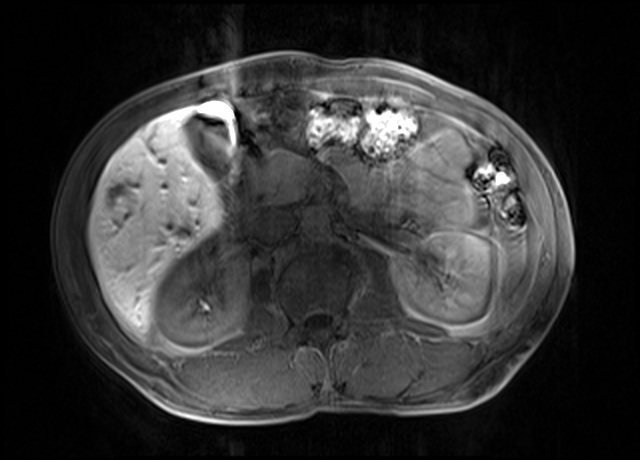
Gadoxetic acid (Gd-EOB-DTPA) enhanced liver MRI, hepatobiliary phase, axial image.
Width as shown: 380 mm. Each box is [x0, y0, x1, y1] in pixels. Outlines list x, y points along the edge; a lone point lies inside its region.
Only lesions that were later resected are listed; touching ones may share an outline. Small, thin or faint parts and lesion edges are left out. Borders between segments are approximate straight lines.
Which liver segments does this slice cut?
Segments V and VI.
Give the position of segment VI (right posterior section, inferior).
Outline 94,218 207,224 215,226 215,229 205,241 180,253 163,268 153,290 149,323 147,327 138,327 132,325 102,291 90,245 90,226.
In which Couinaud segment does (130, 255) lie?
Segment VI (right posterior section, inferior).
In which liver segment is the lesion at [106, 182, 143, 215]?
Segment V.
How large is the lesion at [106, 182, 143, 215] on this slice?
About 24 mm.
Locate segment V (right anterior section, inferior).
Outline 184,108 189,108 191,115 179,126 179,133 203,171 215,182 219,197 225,204 225,217 217,225 111,215 94,217 100,182 114,154 154,120.
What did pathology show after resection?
Solitary necrotic nodules of the liver.